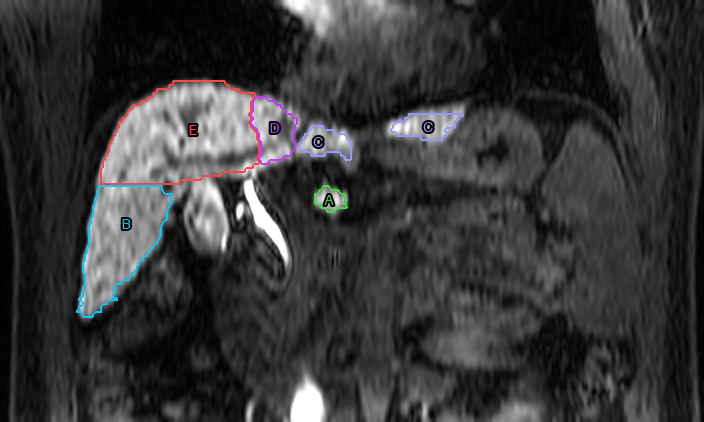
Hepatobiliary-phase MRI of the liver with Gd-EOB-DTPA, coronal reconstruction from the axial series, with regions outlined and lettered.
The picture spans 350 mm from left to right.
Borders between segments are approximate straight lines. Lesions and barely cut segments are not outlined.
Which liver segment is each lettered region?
A: S1
B: S5
C: S2
D: S4
E: S8